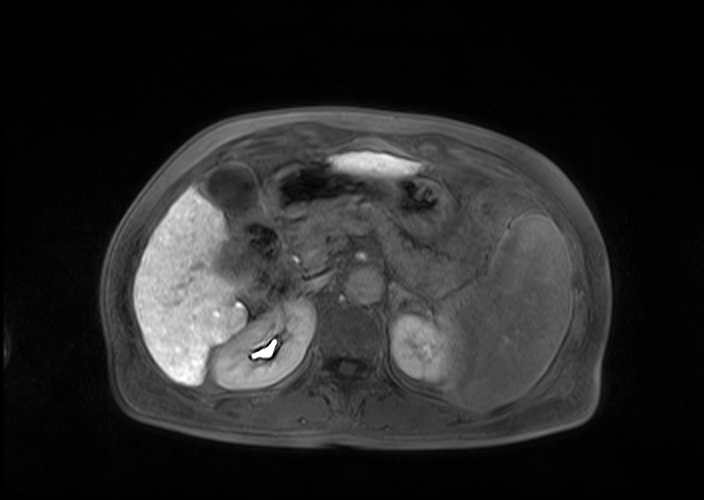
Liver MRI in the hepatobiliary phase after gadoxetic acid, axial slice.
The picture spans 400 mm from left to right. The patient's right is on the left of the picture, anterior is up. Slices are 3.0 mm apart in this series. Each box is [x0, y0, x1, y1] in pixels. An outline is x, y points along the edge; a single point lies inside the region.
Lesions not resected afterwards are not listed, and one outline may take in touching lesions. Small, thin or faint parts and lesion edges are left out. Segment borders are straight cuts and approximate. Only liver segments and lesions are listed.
S3 occupies [330, 152, 421, 179]. S5 occupies [136, 188, 259, 305]. S6 is seen at [138, 290, 245, 385]. The hepatic lesion is seen at [212, 238, 259, 281], lying in S5, 29 mm across on this slice, hypointense relative to the liver.